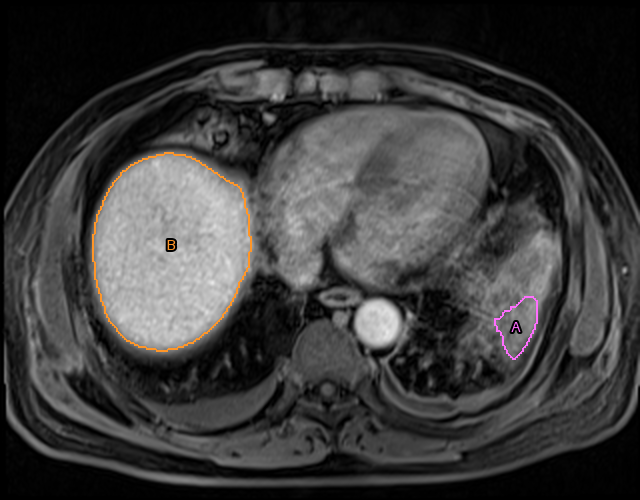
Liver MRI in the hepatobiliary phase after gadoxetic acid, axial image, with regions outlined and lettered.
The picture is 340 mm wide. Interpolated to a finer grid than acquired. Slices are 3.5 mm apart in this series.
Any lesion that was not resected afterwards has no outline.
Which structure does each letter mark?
A: spleen
B: liver